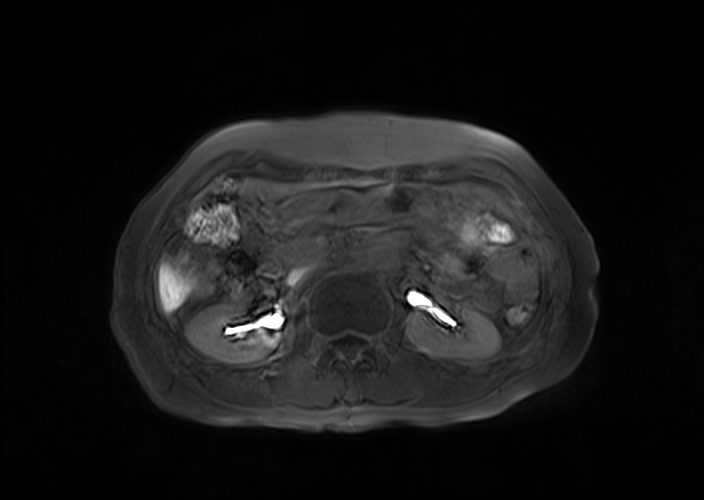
Liver MRI in the hepatobiliary phase after gadoxetic acid, axial slice.
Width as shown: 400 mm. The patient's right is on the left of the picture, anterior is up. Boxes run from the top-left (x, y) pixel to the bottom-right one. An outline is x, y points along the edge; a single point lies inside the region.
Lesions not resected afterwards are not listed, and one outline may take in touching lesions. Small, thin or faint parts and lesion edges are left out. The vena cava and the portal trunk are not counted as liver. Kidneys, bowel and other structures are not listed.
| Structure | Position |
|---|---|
| liver | (160, 270) to (183, 307) |
| right paraspinal musculature | (300, 385) |
| left paraspinal musculature | (427, 383) |
This slice passes through no resected lesion.